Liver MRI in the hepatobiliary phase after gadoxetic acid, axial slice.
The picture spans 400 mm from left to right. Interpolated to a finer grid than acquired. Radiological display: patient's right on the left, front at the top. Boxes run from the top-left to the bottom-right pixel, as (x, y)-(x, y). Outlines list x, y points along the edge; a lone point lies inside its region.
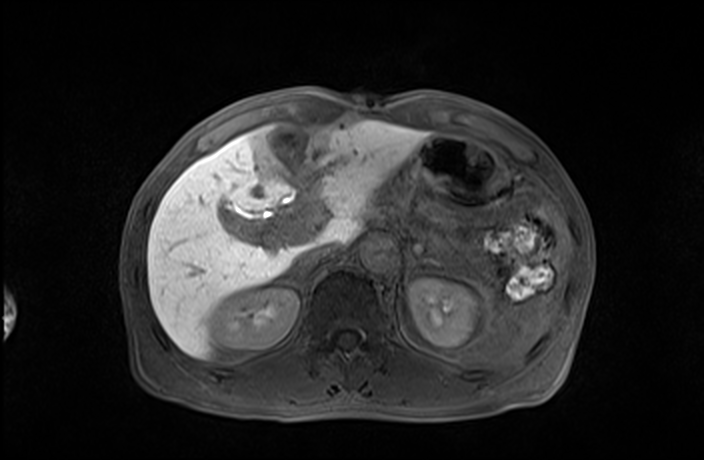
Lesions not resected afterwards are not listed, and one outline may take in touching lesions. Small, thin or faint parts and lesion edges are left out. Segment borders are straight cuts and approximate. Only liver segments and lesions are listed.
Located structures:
- Segment I (caudate lobe): outline (336, 216) (363, 218) (365, 227) (358, 231) (353, 239) (345, 243) (328, 243) (327, 245) (314, 247) (311, 251) (296, 251) (296, 246) (303, 246) (314, 236) (321, 234) (322, 230)
- Segment III (left lateral section, inferior): (312, 120)-(429, 227)
- Segment IV (left medial section): outline (282, 122) (301, 124) (309, 130) (323, 222) (319, 233) (308, 231) (295, 247) (220, 151) (230, 140) (248, 130) (279, 126)
- Segment V (right anterior section, inferior): outline (218, 148) (293, 244) (295, 257) (289, 263) (148, 265) (148, 232) (160, 200) (194, 162)
- Segment VI (right posterior section, inferior): outline (204, 264) (289, 264) (289, 269) (267, 283) (238, 289) (216, 303) (205, 320) (209, 357) (194, 359) (178, 349) (158, 323) (150, 303) (146, 266)
- Focal liver lesion: (266, 122)-(311, 175); in segment IV; measuring 32 mm on this slice; hypointense relative to the liver